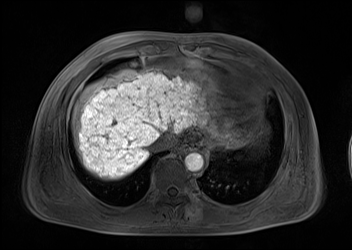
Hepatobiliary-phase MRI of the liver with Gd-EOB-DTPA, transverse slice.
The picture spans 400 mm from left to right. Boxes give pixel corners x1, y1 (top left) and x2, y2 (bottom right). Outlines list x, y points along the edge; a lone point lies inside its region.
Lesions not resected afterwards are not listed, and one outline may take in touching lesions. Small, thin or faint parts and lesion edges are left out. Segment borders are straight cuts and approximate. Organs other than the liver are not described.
{"segment 2": "(183, 103)", "segment 4": "(140, 97)", "segment 7": "(115, 165)", "segment 8": "(105, 127)"}